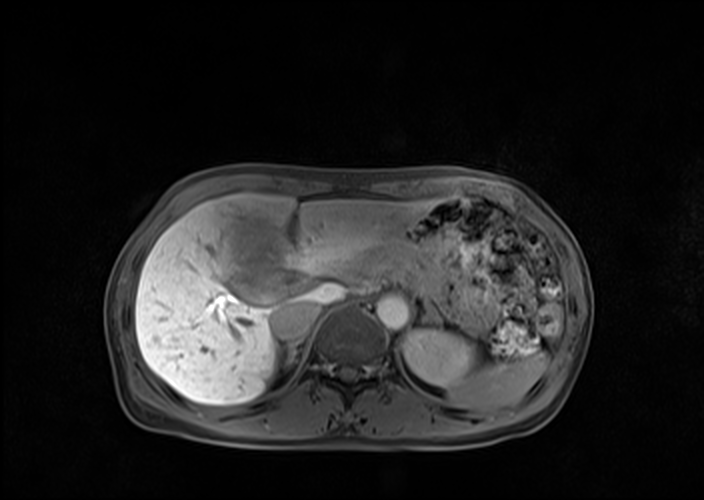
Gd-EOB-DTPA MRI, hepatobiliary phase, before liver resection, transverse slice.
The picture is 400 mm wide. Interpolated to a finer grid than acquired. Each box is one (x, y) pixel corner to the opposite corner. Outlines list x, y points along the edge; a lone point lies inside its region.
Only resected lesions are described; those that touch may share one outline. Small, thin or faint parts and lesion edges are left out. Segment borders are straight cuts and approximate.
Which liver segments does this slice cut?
Segments 1, 3, 4, 7 and 8.
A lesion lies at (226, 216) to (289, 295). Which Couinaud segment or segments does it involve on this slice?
Segment 4.
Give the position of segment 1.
Outline 322,282 337,282 338,284 345,286 343,299 341,301 332,301 331,303 316,303 315,301 298,301 297,303 292,303 292,298 294,296 299,296 304,292 311,292 318,284 321,284.
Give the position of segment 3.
Outline 316,200 423,202 423,205 406,215 389,235 350,255 333,269 310,275 302,271 300,206.
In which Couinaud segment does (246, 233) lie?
Segment 4.